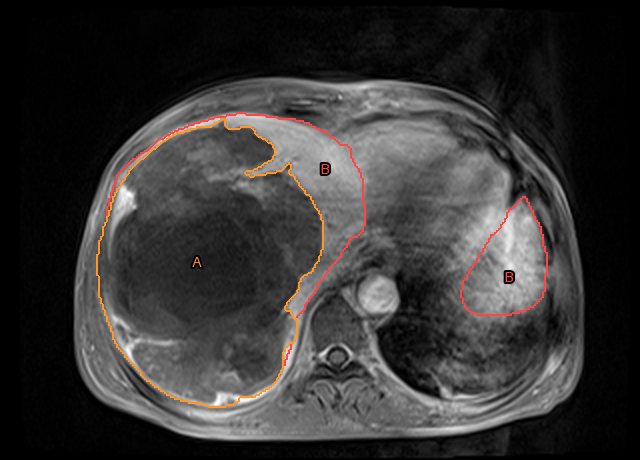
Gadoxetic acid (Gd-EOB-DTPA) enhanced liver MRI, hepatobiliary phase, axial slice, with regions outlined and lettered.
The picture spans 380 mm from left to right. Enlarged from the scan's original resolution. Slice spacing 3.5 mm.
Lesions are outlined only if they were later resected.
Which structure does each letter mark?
A: liver lesion (later resected)
B: liver